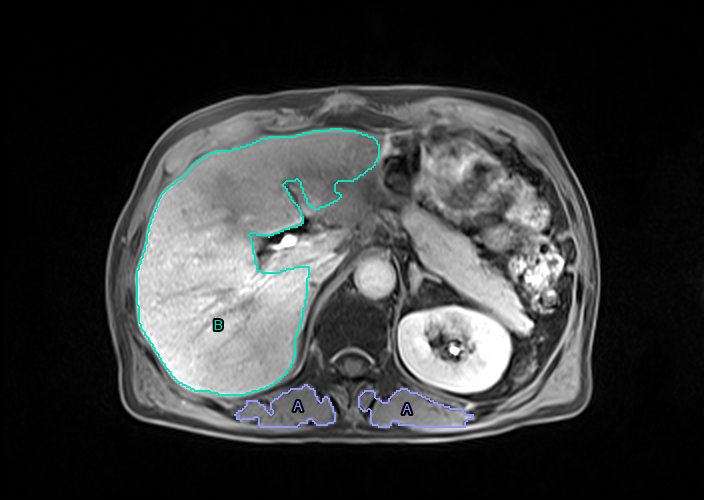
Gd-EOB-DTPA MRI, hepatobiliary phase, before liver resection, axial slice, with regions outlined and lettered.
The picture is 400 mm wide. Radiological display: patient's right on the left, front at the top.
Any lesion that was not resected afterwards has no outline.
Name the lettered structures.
A: back muscle group (paraspinal)
B: liver